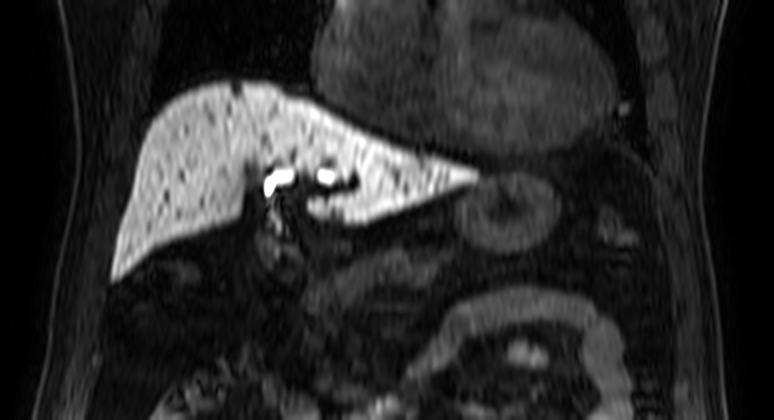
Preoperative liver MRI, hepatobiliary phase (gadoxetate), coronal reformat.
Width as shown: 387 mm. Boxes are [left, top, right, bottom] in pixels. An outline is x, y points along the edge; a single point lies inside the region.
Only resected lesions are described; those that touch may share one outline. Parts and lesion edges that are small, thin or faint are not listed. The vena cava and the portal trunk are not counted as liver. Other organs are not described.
The liver is seen at outline 233,76 268,76 295,96 332,108 345,124 392,136 425,156 464,164 475,174 470,183 453,183 450,191 433,191 428,199 403,203 368,219 317,219 308,205 332,190 330,179 312,171 247,171 245,202 236,219 149,247 124,279 113,279 136,165 154,117 181,92. The liver lesion is seen at outline 405,156 427,157 429,166 435,170 415,171 413,174 418,176 421,180 434,180 439,185 434,191 382,190 380,181 392,180 394,178 392,173 386,169 402,168 404,166 402,161, measuring 30 mm on this slice.